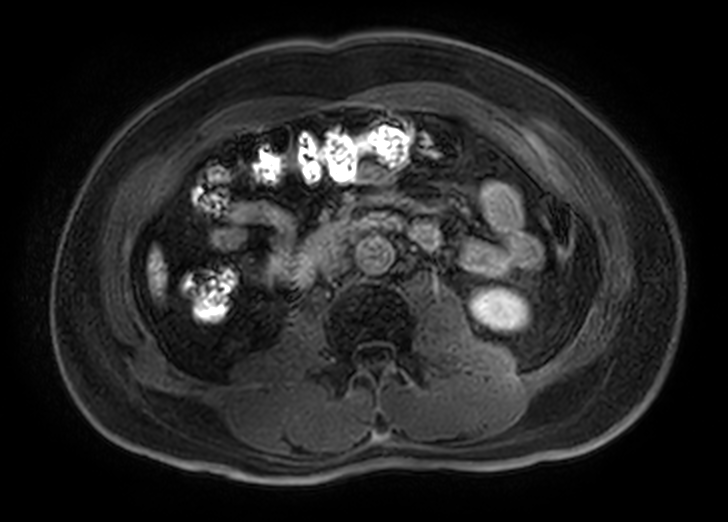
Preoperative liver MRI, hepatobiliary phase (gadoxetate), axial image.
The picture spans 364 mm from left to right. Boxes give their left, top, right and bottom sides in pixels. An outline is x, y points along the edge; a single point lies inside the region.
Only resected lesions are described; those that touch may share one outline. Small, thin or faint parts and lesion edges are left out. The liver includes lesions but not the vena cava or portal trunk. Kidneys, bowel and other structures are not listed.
The right paraspinal muscle group occupies left=226, top=388, right=367, bottom=455. The left paraspinal muscle group occupies left=382, top=378, right=527, bottom=439.
No resected lesion lies on this slice.